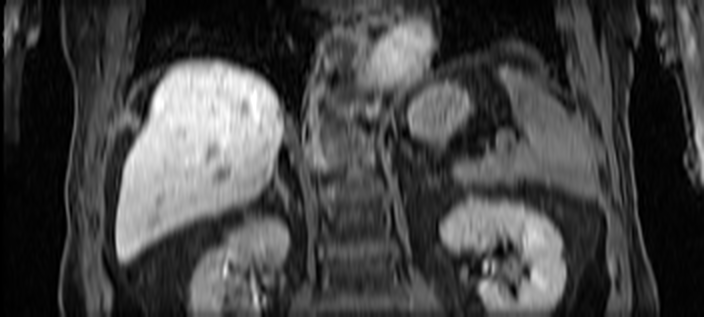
Gd-EOB-DTPA MRI, hepatobiliary phase, before liver resection, coronal reconstruction from the axial series.
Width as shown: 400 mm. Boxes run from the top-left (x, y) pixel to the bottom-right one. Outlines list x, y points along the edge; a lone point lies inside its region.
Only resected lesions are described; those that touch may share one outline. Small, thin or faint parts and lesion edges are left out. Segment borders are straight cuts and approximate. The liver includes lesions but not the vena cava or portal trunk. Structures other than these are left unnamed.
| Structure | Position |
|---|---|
| liver | outline 177,63 230,63 233,69 254,74 269,85 281,117 281,135 273,167 269,178 250,200 239,200 236,205 211,210 208,216 194,216 192,221 183,221 171,231 163,231 152,242 145,242 132,258 119,258 116,217 124,170 132,149 148,125 158,85 |
| spleen | outline 511,79 528,79 561,107 583,144 591,181 587,194 565,189 544,173 509,173 506,168 498,173 463,173 458,167 532,162 530,157 484,157 485,153 530,151 530,133 |
This slice passes through no resected lesion.